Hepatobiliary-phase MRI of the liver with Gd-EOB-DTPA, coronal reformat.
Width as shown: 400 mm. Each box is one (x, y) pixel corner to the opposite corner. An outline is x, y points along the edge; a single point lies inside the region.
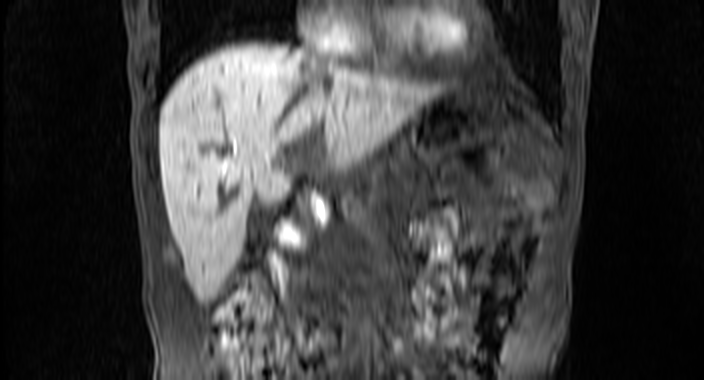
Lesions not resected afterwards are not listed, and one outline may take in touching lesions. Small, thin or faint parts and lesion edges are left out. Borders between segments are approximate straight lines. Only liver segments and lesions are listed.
Segment 2 occupies outline 332,69 353,69 355,74 372,74 375,79 412,79 414,84 436,84 439,93 436,99 429,101 428,110 419,110 413,120 389,141 321,142 326,122 338,104 338,96 332,88. Segment 3 is seen at outline 324,143 379,143 379,146 376,152 369,152 362,163 354,163 352,168 331,168 328,173 312,173 320,162. Segment 4: outline 260,48 287,48 290,57 300,53 331,69 337,96 319,138 319,162 311,173 291,175 280,205 258,199 256,170 270,143 278,141 302,75 294,72 292,62 269,57. Segment 5 is seen at outline 158,148 267,148 255,170 257,199 247,207 245,241 237,262 219,286 214,300 201,300 190,288 184,273 182,254 170,230 170,217 160,183. Segment 8 occupies outline 216,48 259,48 269,58 292,63 293,72 301,75 297,80 301,88 287,106 277,141 271,141 268,147 158,147 160,112 172,85 193,63 205,53 214,53.
This slice passes through no resected lesion.